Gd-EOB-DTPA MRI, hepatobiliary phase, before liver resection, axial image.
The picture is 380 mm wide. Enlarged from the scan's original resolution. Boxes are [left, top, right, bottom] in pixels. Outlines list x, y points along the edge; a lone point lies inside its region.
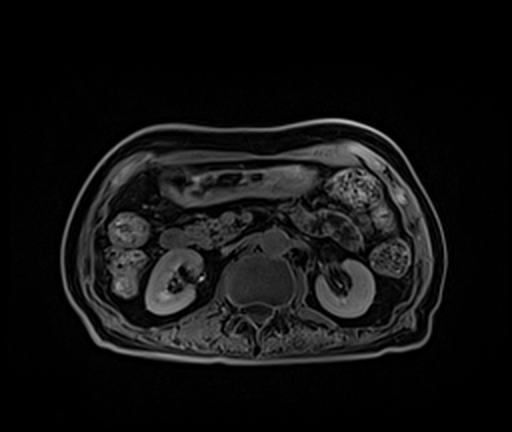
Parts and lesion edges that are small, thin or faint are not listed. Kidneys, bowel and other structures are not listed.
The right paraspinal muscle group is seen at outline 206,316 219,316 224,322 229,320 235,333 247,338 247,351 196,351 191,347 162,345 152,337 156,332 187,326 203,320. The left paraspinal muscle group lies at outline 294,324 305,326 308,330 327,330 328,332 355,330 357,337 347,345 336,345 321,351 264,351 264,342 268,338 279,336 280,328 283,328 283,333 287,334 290,331 290,326.